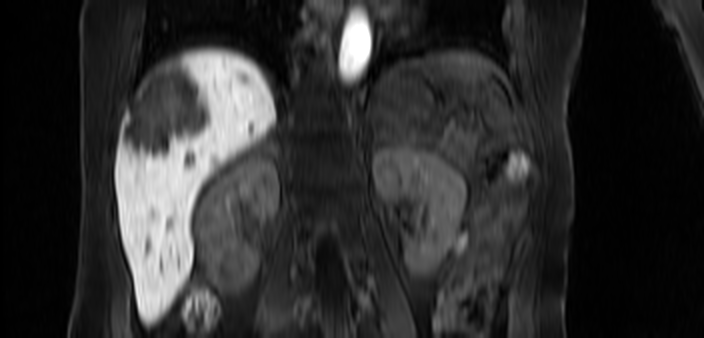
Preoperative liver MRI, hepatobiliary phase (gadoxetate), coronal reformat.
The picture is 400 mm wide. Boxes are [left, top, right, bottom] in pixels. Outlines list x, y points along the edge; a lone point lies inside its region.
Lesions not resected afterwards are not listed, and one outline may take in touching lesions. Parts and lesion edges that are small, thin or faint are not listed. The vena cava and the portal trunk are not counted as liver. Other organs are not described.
The liver lies at [114, 48, 275, 326]. The focal liver lesion occupies [124, 58, 207, 152], measuring 59 mm on this slice, hypointense relative to the liver.